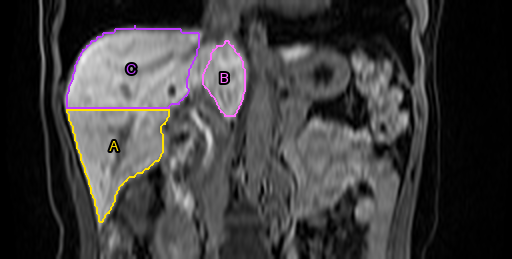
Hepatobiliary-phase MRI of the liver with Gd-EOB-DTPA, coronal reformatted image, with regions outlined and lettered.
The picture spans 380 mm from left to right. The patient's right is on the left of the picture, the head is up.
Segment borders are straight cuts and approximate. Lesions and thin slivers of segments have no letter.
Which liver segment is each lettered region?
A: Couinaud segment V
B: Couinaud segment I
C: Couinaud segment VIII